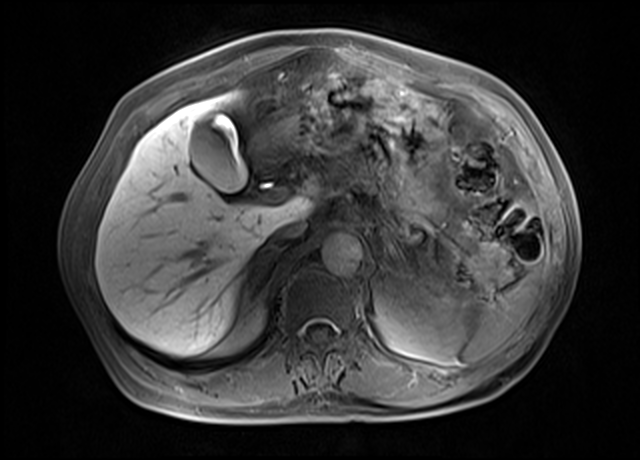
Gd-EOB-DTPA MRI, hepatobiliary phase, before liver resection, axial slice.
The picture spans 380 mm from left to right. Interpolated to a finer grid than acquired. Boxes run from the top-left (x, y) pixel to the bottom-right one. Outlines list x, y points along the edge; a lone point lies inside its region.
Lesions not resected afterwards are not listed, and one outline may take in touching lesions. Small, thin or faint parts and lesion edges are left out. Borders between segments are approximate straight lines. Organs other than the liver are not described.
Segment 1 occupies (278, 194) to (311, 223). Segment 4 lies at outline 224,96 229,96 229,99 222,101 207,113 204,113 193,122 191,127 188,127 174,115 178,110 186,106 205,102 206,100 223,98. Segment 5 is seen at outline 170,116 191,128 189,169 202,182 230,206 277,208 281,225 267,235 100,233 108,202 138,142. Segment 6 is seen at (96, 234) to (265, 355).
No resected lesion lies on this slice.